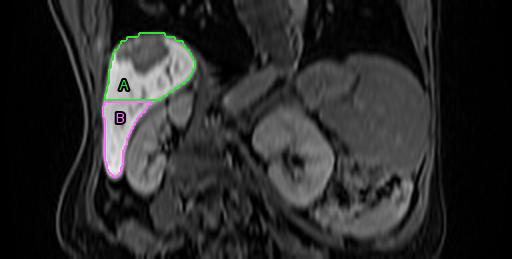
Gd-EOB-DTPA MRI, hepatobiliary phase, before liver resection, coronal reformat, with regions outlined and lettered.
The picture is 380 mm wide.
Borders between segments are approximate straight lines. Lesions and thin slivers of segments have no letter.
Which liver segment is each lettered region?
A: segment VII
B: segment VI